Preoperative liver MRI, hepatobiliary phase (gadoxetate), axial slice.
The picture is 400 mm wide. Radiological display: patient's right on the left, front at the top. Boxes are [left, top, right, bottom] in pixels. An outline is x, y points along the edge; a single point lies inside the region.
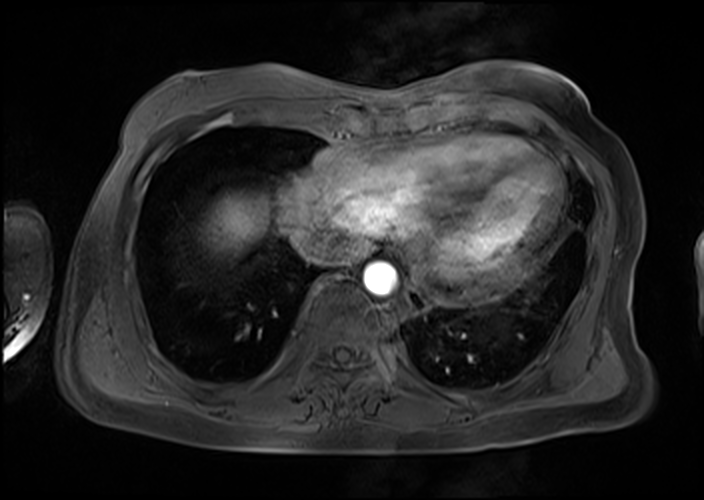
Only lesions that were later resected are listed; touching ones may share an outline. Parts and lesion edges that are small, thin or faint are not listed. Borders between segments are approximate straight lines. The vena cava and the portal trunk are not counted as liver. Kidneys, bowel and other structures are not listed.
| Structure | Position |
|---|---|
| liver | outline 230,200 245,200 257,206 263,212 263,227 245,241 216,245 212,226 218,210 |
No lesion that was later resected is cut by this slice.